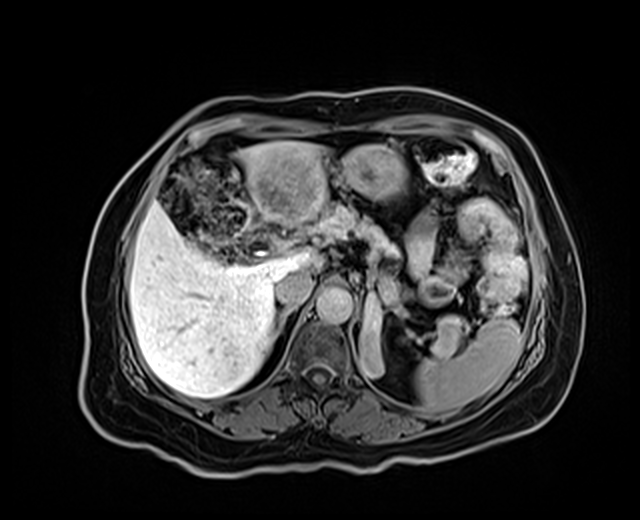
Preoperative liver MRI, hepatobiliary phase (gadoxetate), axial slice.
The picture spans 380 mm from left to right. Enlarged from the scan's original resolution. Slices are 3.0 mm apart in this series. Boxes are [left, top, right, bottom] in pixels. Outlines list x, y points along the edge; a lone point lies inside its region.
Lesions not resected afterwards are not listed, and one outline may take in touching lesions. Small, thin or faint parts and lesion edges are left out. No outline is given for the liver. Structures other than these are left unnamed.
Spleen: outline 502,322 509,322 519,332 519,355 503,375 471,399 445,409 428,409 416,395 416,370 422,362 449,362 450,358 463,354 470,344 475,344 486,328. The focal liver lesion occupies outline 284,142 311,146 321,156 327,170 327,201 317,210 317,215 297,223 270,219 252,199 252,168 256,156 262,148, measuring 51 mm on this slice.